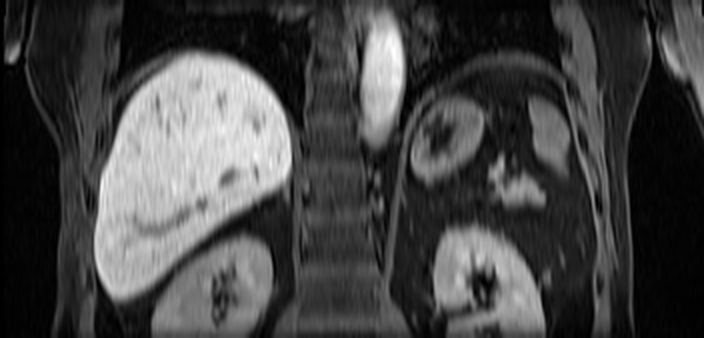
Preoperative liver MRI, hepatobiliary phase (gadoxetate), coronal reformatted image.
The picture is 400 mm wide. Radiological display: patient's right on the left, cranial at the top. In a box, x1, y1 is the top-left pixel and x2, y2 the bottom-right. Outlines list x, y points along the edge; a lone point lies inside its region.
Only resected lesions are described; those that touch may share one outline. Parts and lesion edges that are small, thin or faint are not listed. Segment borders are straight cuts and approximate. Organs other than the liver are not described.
Segment 6: x1=94 y1=137 x2=291 y2=300. Segment 7: x1=116 y1=53 x2=289 y2=136.
This slice passes through no resected lesion.